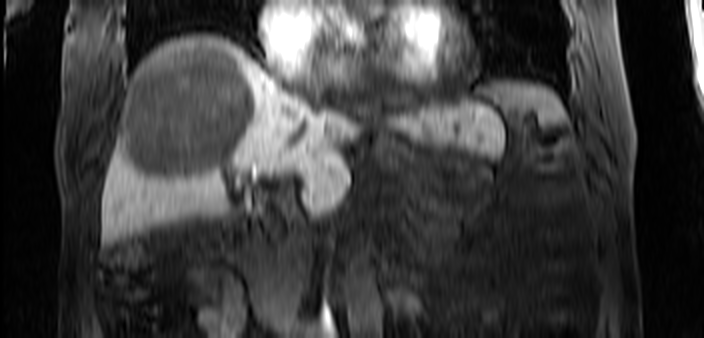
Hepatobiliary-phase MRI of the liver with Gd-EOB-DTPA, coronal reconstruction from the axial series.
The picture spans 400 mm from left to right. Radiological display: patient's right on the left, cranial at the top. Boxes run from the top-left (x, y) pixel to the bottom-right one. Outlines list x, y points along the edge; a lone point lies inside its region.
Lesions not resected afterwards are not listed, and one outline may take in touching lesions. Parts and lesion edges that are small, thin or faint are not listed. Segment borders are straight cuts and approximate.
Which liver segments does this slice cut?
Segments 1, 2, 3, 4, 5 and 8.
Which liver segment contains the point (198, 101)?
Segment 8.
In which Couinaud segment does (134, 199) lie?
Segment 5.
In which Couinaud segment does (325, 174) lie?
Segment 1.
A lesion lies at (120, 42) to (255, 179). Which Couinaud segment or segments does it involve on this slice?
Segment 8.
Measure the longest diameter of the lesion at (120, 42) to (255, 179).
About 89 mm.
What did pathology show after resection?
Hepatocellular carcinoma.